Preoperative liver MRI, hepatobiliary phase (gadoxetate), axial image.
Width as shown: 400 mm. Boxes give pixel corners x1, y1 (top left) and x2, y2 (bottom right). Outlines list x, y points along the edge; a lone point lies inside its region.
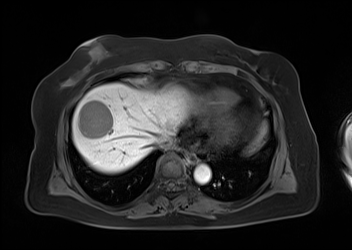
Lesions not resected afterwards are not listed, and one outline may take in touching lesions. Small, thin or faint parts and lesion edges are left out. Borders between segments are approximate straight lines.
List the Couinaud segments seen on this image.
Segments II, IV, VII and VIII.
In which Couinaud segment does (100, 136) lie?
Segment VIII (right anterior section, superior).
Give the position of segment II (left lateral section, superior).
x1=154 y1=86 x2=191 y2=134.
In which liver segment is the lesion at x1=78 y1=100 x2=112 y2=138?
Segment VIII.
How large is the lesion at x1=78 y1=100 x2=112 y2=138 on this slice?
About 46 mm.
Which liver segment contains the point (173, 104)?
Segment II (left lateral section, superior).
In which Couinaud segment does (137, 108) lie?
Segment IV (left medial section).
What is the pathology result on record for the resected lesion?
Hepatocellular carcinoma.